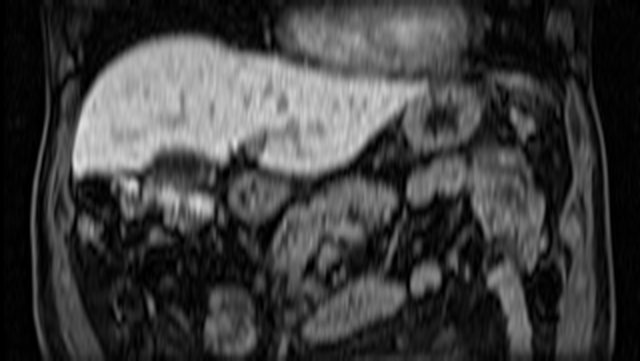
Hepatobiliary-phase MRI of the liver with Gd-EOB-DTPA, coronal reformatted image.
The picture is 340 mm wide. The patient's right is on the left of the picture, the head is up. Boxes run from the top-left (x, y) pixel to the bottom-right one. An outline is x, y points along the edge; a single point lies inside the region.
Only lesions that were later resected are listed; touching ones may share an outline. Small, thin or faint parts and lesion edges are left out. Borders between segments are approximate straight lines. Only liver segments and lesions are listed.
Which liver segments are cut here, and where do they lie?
Segment II (left lateral section, superior) lies at outline 294,62 308,62 311,68 366,68 369,73 382,73 385,79 426,79 427,88 424,95 407,95 400,101 389,114 391,122 368,140 262,140 286,105 286,91 294,83. Segment III (left lateral section, inferior) is seen at outline 266,141 365,141 365,145 354,163 341,163 330,174 271,174 268,168 256,167 258,153. Segment IV (left medial section) is seen at outline 192,39 222,39 233,51 293,62 293,83 285,91 285,105 269,133 261,140 245,140 229,153 226,163 211,163 206,151 190,145 196,54. Segment V (right anterior section, inferior) is seen at outline 72,158 149,158 149,162 146,168 131,168 128,174 87,174 85,179 74,179. Segment VIII (right anterior section, superior) lies at outline 163,34 190,34 195,46 191,63 193,139 189,145 167,146 164,151 155,151 152,157 72,157 76,119 100,74 115,56 128,51 131,45 140,45 143,39 161,39.